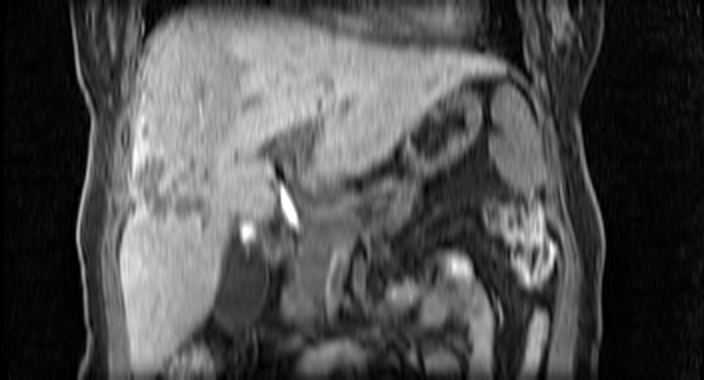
Gd-EOB-DTPA MRI, hepatobiliary phase, before liver resection, coronal reconstruction from the axial series.
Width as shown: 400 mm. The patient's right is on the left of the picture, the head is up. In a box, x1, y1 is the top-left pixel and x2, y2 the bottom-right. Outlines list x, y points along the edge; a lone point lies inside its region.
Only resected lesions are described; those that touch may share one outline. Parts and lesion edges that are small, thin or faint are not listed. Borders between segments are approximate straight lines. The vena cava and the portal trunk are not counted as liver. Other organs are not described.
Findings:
- Liver: outline 187,5 250,5 371,53 468,53 505,67 465,78 401,133 380,168 320,194 302,170 328,141 324,126 244,163 244,179 267,180 275,215 229,233 209,315 153,379 138,379 120,283 134,209 128,101 154,27
- Spleen: x1=492 y1=84 x2=543 y2=189
- Hepatic lesion: x1=134 y1=158 x2=215 y2=226; lying in segment V; longest diameter 49 mm here